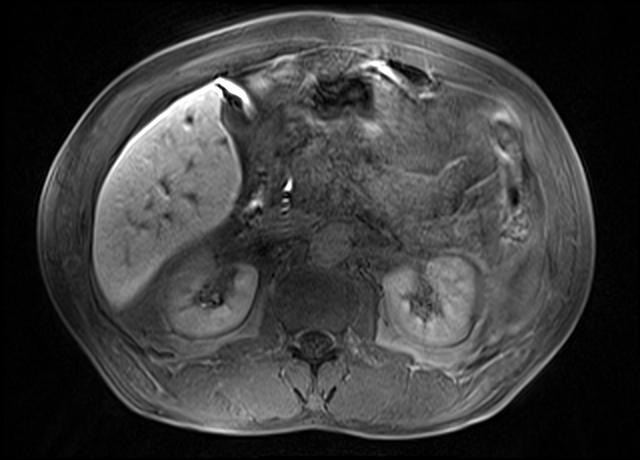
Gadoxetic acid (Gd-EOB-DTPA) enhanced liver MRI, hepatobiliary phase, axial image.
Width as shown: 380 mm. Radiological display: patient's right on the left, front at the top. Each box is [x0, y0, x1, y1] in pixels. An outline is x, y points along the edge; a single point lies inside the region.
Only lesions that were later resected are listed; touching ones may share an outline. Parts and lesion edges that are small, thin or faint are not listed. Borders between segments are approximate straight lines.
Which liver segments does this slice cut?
Segments V and VI.
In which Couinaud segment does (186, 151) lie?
Segment V.
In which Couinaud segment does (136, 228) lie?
Segment VI.